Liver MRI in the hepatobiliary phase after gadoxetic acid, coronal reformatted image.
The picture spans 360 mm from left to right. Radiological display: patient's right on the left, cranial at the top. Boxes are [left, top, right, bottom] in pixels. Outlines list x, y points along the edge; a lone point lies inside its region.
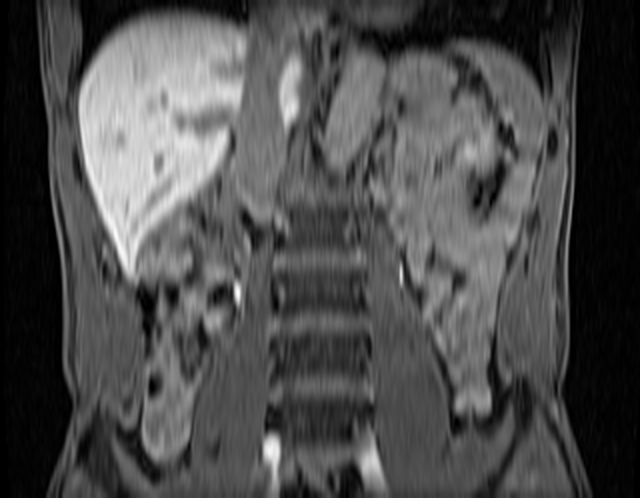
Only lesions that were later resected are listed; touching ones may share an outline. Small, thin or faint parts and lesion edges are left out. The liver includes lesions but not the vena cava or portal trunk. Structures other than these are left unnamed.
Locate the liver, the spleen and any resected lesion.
Liver: [74, 12, 247, 273] and [276, 56, 305, 130]. Spleen: outline 455,44 498,44 526,68 529,79 539,88 545,129 530,167 518,166 520,144 516,141 516,119 508,110 508,101 496,98 494,82 488,79 485,68 469,61 460,49 454,48.